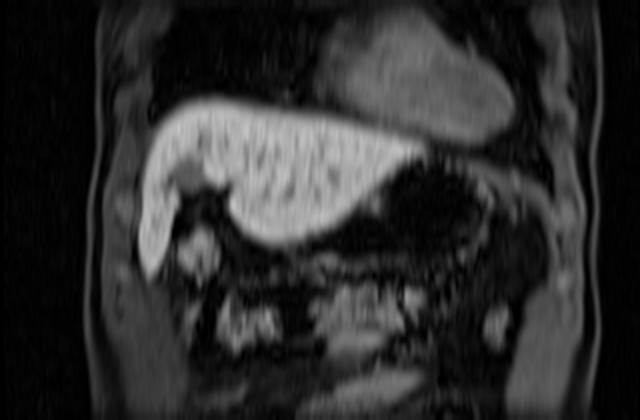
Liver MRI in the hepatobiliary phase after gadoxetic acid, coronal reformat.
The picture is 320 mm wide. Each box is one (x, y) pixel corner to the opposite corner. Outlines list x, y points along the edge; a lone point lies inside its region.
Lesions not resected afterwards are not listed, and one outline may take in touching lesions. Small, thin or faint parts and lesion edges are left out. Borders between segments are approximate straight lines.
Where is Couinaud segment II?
Outline 311,112 320,112 323,119 370,119 373,126 388,126 391,133 412,133 415,140 425,141 423,152 286,153 286,148 310,124.
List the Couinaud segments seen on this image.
Couinaud segments II, III, IV and V.
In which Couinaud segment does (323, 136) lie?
Couinaud segment II.
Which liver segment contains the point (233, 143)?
Couinaud segment IV.
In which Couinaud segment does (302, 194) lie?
Couinaud segment III.